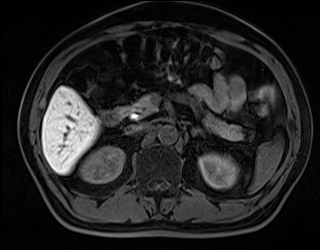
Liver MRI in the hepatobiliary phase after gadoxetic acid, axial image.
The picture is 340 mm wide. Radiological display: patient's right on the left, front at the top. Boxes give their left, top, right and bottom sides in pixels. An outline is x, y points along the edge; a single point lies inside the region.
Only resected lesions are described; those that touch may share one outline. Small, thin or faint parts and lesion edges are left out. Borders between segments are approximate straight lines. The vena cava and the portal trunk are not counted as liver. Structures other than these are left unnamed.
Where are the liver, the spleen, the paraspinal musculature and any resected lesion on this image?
The liver occupies outline (61, 85) (71, 88) (83, 100) (98, 121) (101, 132) (100, 136) (88, 148) (71, 171) (65, 176) (59, 175) (50, 166) (42, 147) (44, 115) (54, 92). The spleen is seen at outline (277, 136) (279, 136) (282, 140) (279, 162) (270, 175) (254, 191) (250, 193) (248, 189) (251, 186) (256, 172) (259, 149) (265, 143) (270, 143). The right paraspinal musculature occupies outline (129, 192) (134, 194) (139, 203) (143, 196) (155, 198) (155, 211) (142, 222) (133, 224) (130, 217) (121, 222) (103, 221) (85, 215) (74, 205) (74, 199) (80, 197) (97, 202) (98, 208) (118, 193). The left paraspinal musculature occupies outline (184, 195) (201, 197) (219, 209) (221, 203) (241, 203) (244, 210) (231, 217) (196, 222) (192, 222) (190, 218) (176, 221) (173, 218) (173, 208) (166, 213) (161, 211) (163, 197) (175, 197) (179, 203).